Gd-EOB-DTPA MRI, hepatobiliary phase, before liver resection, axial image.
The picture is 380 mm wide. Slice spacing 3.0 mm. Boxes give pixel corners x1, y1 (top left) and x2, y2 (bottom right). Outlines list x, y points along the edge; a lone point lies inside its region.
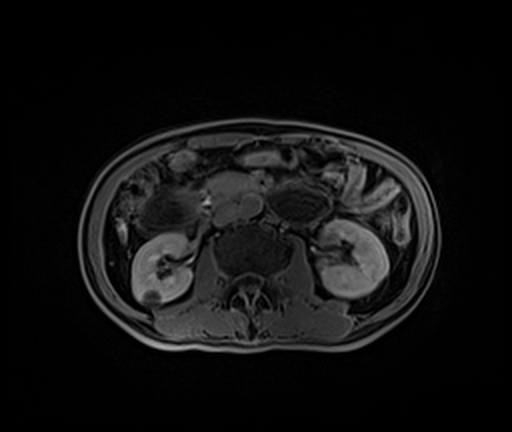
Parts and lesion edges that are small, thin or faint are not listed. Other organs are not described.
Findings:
- Right paraspinal musculature: outline 210,300 219,300 222,310 241,310 247,316 247,329 237,337 172,337 164,335 154,327 154,322 160,316 181,314
- Left paraspinal musculature: outline 292,296 301,296 316,308 323,308 328,312 349,316 353,320 351,331 345,337 266,337 262,335 254,325 254,318 258,315 258,312 260,310 277,310 284,300